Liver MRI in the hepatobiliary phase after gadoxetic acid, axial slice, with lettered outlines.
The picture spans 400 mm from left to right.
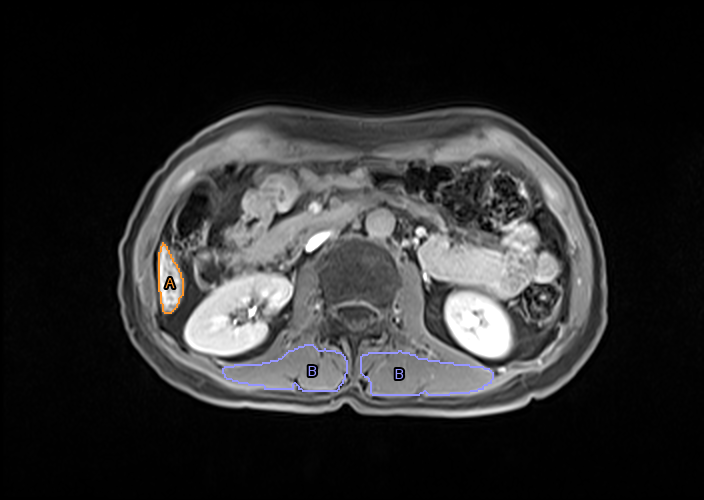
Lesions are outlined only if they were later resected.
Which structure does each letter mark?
A: liver
B: back muscle group (paraspinal)